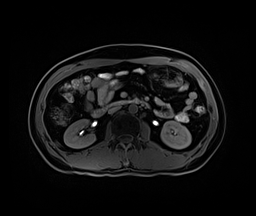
Gadoxetic acid (Gd-EOB-DTPA) enhanced liver MRI, hepatobiliary phase, axial slice.
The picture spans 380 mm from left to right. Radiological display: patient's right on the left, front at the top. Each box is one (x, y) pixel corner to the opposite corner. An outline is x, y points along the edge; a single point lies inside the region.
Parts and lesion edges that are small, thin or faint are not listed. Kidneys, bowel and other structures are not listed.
{"right paraspinal muscle group (erector spinae)": "(69, 147) to (123, 167)", "left paraspinal muscle group (erector spinae)": "(128, 149) to (185, 167)"}